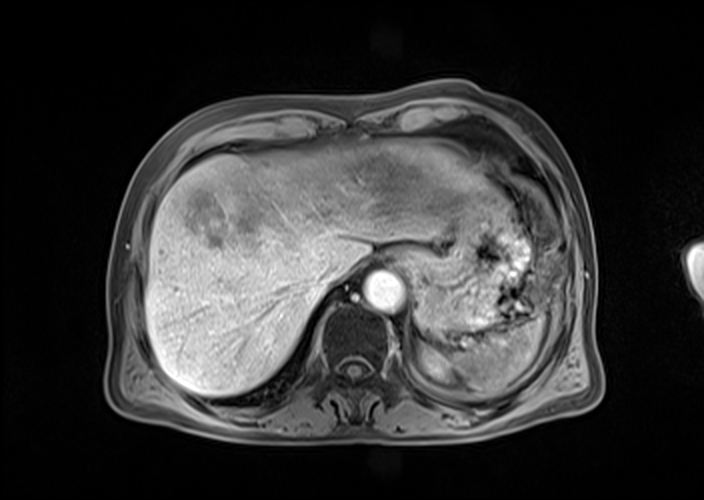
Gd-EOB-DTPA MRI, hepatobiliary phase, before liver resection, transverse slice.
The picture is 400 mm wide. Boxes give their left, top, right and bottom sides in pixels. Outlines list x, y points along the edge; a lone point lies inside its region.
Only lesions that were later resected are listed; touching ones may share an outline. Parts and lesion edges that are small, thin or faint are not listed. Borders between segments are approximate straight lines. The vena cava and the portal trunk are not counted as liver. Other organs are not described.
The liver is seen at outline (416, 142) (449, 152) (475, 176) (471, 187) (447, 196) (445, 225) (437, 237) (372, 241) (371, 251) (345, 273) (336, 275) (326, 267) (319, 278) (323, 291) (291, 351) (263, 381) (249, 389) (208, 395) (182, 385) (164, 371) (152, 347) (146, 315) (150, 248) (156, 214) (182, 176) (216, 156) (261, 158) (278, 152) (313, 156) (326, 150). Spleen: outline (534, 320) (543, 322) (541, 343) (535, 348) (531, 361) (513, 379) (497, 389) (478, 389) (462, 377) (454, 361) (456, 352) (477, 354) (482, 348) (499, 346) (520, 326) (529, 326). The lesion occupies outline (206, 188) (217, 194) (217, 201) (225, 212) (227, 241) (221, 249) (206, 247) (202, 240) (190, 233) (186, 227) (188, 204) (192, 196) and outline (250, 192) (261, 192) (259, 217) (255, 222) (255, 227) (252, 227) (249, 231) (236, 229) (236, 218) (242, 211), lying in Couinaud segment VIII, measuring 36 mm on this slice (largest piece).